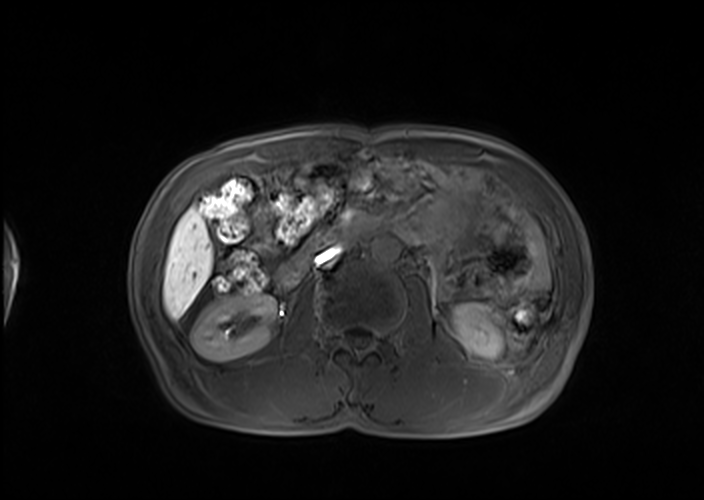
Hepatobiliary-phase MRI of the liver with Gd-EOB-DTPA, axial image.
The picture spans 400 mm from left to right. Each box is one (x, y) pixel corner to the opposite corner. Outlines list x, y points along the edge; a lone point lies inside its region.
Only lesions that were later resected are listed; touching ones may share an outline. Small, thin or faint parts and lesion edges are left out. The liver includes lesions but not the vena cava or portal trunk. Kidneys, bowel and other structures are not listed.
Liver: (162, 206) to (213, 321). The right back muscle group (paraspinal) is seen at (210, 358) to (347, 421). The left back muscle group (paraspinal) lies at (364, 362) to (503, 425).
No lesion that was later resected is cut by this slice.